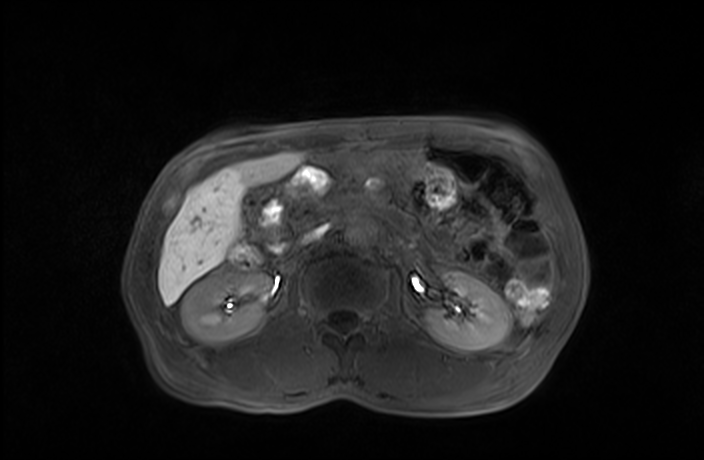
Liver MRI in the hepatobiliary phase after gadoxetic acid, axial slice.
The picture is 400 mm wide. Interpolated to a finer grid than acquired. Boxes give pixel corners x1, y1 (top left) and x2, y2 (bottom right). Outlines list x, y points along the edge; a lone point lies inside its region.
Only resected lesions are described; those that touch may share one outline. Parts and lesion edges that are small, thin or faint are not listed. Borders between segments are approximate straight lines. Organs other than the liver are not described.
Segment IV (left medial section) is seen at outline 276,154 303,154 303,161 283,177 265,183 252,183 249,187 244,187 232,169 244,162 273,158. Segment V (right anterior section, inferior): outline 228,168 235,172 245,188 239,200 239,235 229,251 166,239 168,226 178,215 186,192. Segment VI (right posterior section, inferior) lies at outline 164,240 227,252 217,265 194,279 171,305 162,301 158,291 158,258.
No lesion that was later resected is cut by this slice.